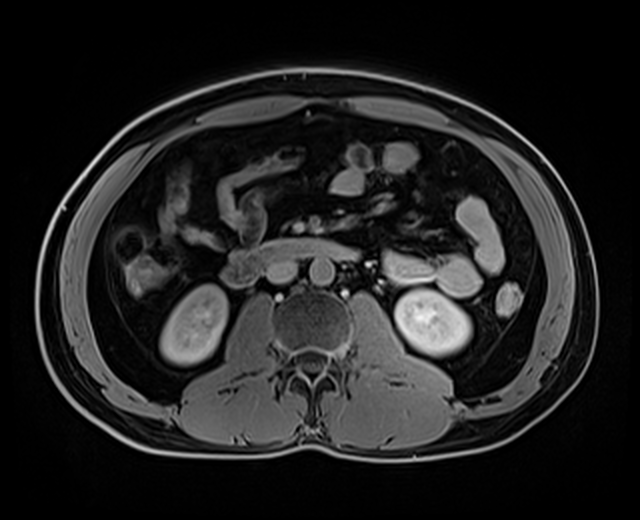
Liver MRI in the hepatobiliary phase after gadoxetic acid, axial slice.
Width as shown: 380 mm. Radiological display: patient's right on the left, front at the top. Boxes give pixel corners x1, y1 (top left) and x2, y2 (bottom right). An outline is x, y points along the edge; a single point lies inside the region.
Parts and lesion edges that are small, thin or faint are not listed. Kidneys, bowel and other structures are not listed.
The right paraspinal musculature lies at x1=180 y1=382 x2=305 y2=441. The left paraspinal musculature lies at x1=320 y1=378 x2=449 y2=445.